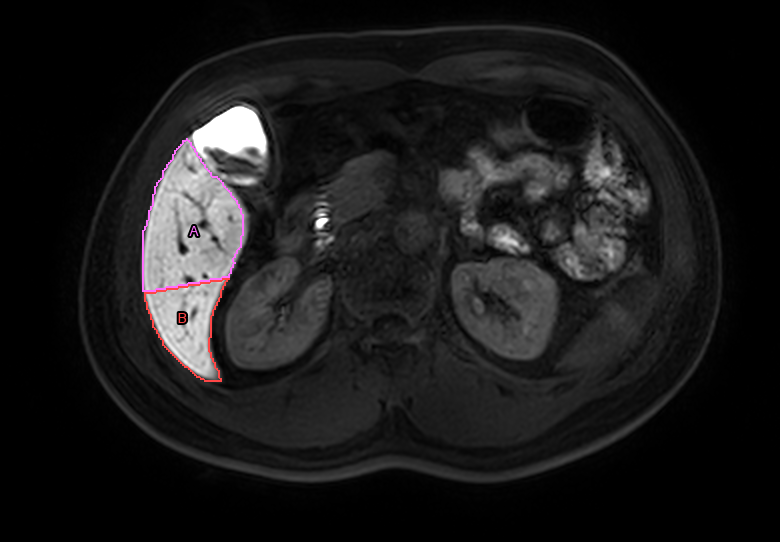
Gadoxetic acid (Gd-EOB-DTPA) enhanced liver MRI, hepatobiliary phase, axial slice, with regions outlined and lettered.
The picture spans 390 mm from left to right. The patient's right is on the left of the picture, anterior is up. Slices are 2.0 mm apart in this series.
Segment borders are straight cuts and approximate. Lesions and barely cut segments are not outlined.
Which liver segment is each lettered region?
A: segment V (right anterior section, inferior)
B: segment VI (right posterior section, inferior)